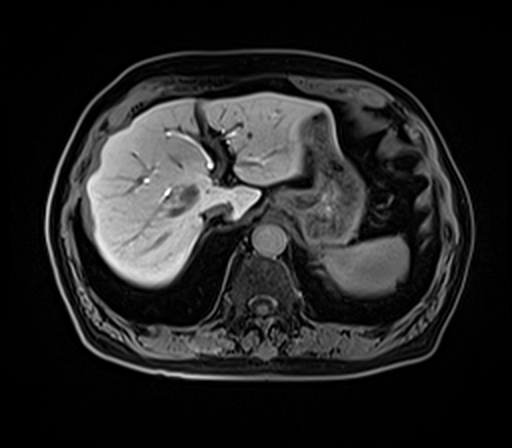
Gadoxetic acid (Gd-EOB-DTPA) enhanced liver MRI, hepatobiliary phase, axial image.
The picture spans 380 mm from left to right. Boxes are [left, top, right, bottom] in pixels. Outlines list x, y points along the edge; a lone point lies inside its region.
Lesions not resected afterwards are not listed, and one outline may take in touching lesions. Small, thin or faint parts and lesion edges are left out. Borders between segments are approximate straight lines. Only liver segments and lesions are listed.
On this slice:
- Segment 1: outline 238,184 257,188 259,197 239,217 230,221 228,216 232,213 232,208 225,203 214,205 210,199 210,192 214,186 231,188
- Segment 3: outline 262,92 317,102 321,104 321,109 308,115 299,126 299,171 279,181 252,185 236,173 236,154 230,147 228,132 214,127 208,121 202,106 204,102 251,96
- Segment 4: outline 176,100 195,102 195,141 205,152 205,171 213,184 209,195 136,119 154,106
- Segment 7: outline 184,208 203,210 201,229 181,269 167,283 136,283 120,275 100,253 94,237 92,212 153,212
- Segment 8: outline 134,120 137,120 203,188 213,204 211,207 153,211 92,211 88,197 88,180 100,167 102,148 114,134 129,128
- Hepatic lesion: outline 188,184 195,184 201,190 201,197 195,203 180,203 180,200 176,197 176,192 182,186; in segment 8; 20 mm across on this slice; hypointense relative to the liver